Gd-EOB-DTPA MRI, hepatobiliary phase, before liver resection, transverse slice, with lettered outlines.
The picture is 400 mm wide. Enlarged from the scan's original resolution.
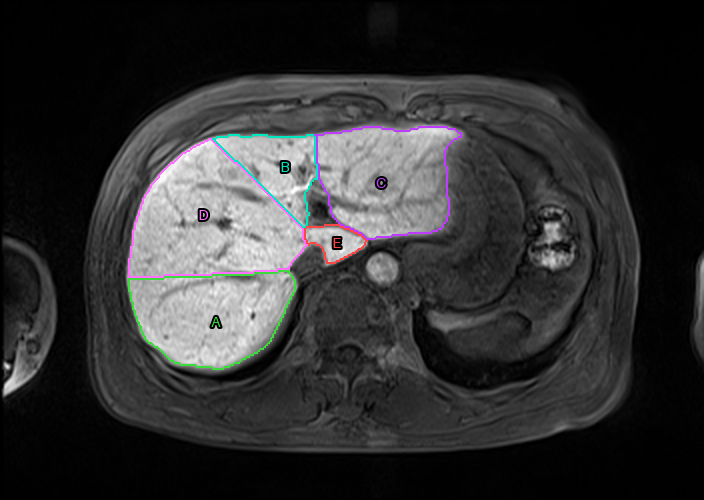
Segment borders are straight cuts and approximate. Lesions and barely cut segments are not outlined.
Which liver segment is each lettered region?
A: Couinaud segment VII
B: Couinaud segment IV
C: Couinaud segment II
D: Couinaud segment VIII
E: Couinaud segment I